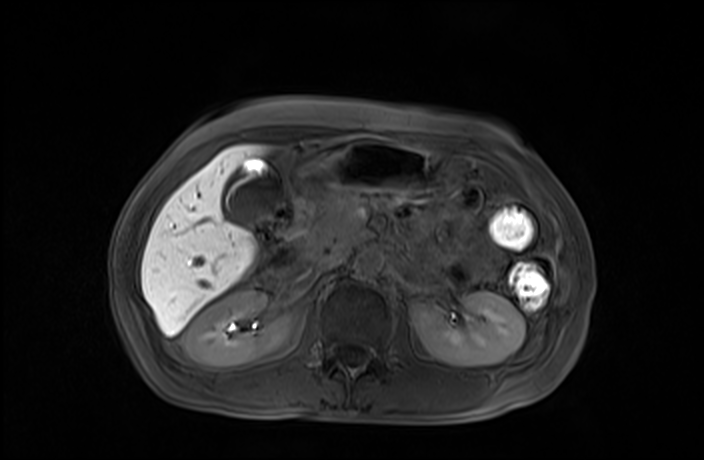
Liver MRI in the hepatobiliary phase after gadoxetic acid, axial image.
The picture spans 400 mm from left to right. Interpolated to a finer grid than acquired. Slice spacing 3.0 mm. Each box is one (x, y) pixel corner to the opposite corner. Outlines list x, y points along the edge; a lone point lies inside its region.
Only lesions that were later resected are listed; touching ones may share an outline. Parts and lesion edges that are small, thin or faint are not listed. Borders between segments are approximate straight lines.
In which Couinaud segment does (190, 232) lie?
Couinaud segment V.
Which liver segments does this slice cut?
Couinaud segments IV, V and VI.
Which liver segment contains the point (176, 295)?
Couinaud segment VI.